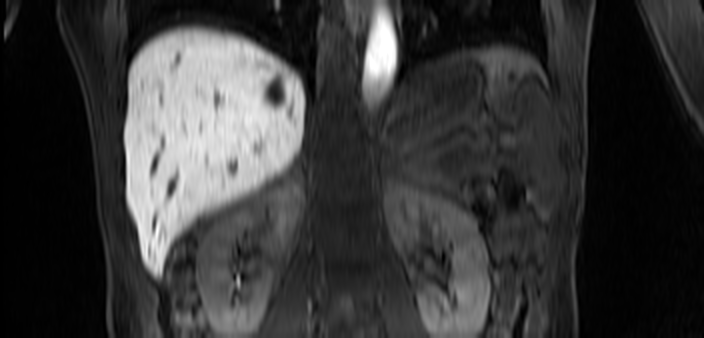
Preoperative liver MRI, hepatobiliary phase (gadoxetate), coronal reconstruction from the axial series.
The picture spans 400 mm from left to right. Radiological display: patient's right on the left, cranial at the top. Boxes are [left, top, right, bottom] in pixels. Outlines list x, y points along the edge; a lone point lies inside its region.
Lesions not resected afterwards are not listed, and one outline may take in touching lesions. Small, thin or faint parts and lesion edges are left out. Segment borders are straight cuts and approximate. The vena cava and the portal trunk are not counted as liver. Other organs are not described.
The liver is seen at [124, 21, 305, 274]. The spleen lies at [518, 74, 559, 194].
No resected lesion lies on this slice.